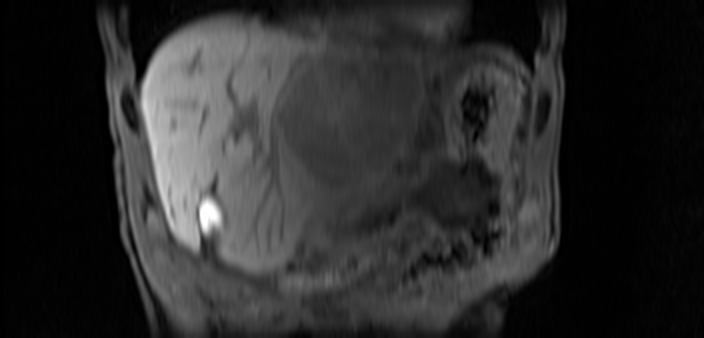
Hepatobiliary-phase MRI of the liver with Gd-EOB-DTPA, coronal reconstruction from the axial series.
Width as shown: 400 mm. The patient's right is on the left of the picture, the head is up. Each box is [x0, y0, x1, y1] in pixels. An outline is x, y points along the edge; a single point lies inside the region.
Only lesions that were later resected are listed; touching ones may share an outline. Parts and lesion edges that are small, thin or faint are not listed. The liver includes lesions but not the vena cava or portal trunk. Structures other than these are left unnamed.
{"liver": "outline 218,11 256,16 277,32 341,48 410,53 425,80 421,125 391,165 391,183 309,210 311,220 293,233 288,268 241,268 220,257 218,239 234,217 222,204 216,173 197,191 199,252 174,236 158,194 140,98 146,70 161,42", "hepatic lesion": "outline 301,53 313,58 321,53 410,53 415,59 413,67 425,80 421,88 427,98 419,101 425,109 417,135 390,168 367,173 358,184 300,178 300,165 286,151 272,107; measuring 94 mm on this slice; darker than the surrounding parenchyma"}